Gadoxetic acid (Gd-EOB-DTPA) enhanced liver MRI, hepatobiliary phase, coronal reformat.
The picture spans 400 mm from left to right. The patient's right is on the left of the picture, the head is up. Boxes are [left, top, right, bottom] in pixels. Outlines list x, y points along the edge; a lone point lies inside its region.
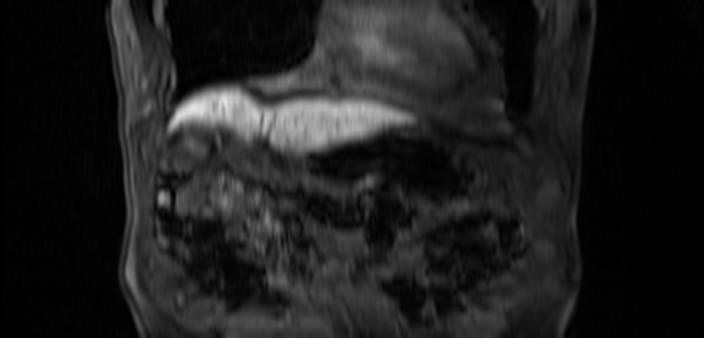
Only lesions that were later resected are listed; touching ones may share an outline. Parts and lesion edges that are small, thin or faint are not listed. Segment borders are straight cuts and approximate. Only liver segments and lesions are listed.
{"segment II": "(308, 110)", "segment III": "(289, 139)", "segment IV": "(249, 120)"}
No lesion that was later resected is cut by this slice.